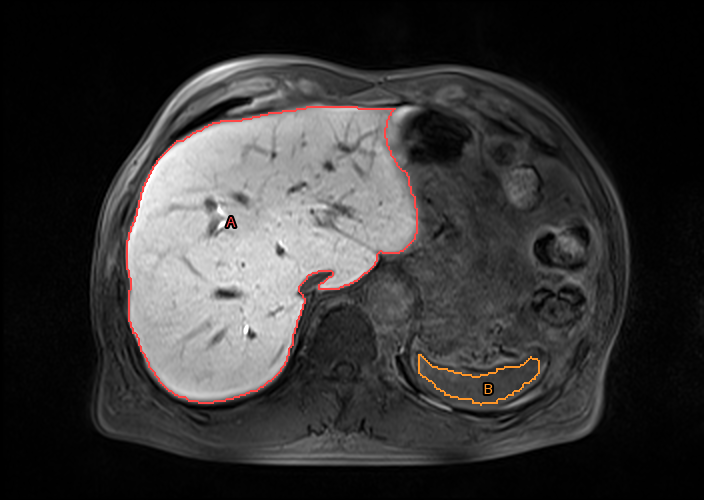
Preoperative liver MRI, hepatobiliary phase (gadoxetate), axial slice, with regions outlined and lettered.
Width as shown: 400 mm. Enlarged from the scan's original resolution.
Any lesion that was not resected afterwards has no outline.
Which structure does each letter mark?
A: liver
B: spleen